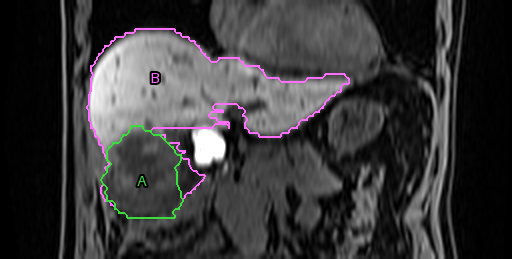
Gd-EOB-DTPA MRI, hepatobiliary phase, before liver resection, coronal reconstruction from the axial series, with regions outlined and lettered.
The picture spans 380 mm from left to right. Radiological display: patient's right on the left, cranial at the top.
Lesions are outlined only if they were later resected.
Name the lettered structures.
A: hepatic lesion (later resected)
B: liver